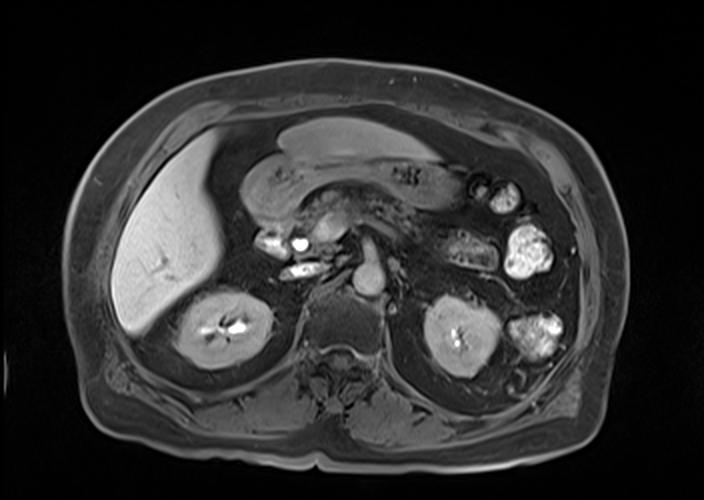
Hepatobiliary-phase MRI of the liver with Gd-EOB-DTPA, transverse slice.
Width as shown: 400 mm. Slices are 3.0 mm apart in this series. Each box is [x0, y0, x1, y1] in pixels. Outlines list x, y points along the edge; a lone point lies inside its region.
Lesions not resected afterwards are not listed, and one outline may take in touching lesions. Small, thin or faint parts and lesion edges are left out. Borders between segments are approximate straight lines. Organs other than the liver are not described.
S3 is seen at [278, 118, 441, 161]. S5 lies at [114, 130, 221, 263]. S6: [112, 264, 215, 335].